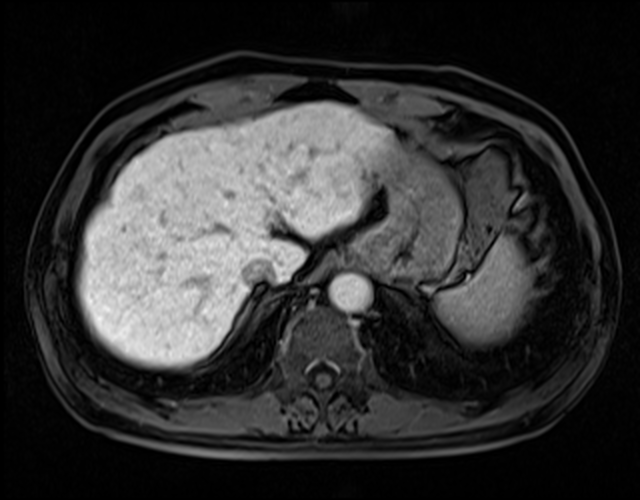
Gadoxetic acid (Gd-EOB-DTPA) enhanced liver MRI, hepatobiliary phase, axial image.
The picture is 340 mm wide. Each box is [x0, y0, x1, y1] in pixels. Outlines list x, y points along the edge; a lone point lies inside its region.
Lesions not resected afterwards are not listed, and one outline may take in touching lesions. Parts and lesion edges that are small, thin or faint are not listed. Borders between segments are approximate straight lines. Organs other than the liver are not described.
Segment I lies at (285, 257). Segment II lies at (318, 153). Segment IV lies at (224, 171). Segment VII lies at (174, 323). Segment VIII: (146, 232). The focal liver lesion occupies [132, 186, 147, 203], in segment VIII, longest diameter 10 mm here.